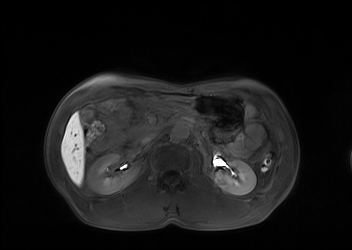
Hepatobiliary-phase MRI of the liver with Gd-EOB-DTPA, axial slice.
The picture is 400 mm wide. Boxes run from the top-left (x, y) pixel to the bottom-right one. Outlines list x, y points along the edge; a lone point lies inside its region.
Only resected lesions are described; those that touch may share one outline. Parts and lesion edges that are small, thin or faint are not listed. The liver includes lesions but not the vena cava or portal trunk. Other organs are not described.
The liver occupies (61, 113) to (83, 184). The right paraspinal musculature lies at (147, 205). The left paraspinal musculature lies at (175, 187) to (247, 223).
No lesion that was later resected is cut by this slice.